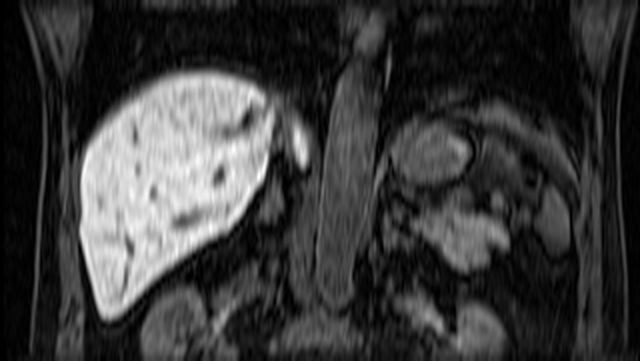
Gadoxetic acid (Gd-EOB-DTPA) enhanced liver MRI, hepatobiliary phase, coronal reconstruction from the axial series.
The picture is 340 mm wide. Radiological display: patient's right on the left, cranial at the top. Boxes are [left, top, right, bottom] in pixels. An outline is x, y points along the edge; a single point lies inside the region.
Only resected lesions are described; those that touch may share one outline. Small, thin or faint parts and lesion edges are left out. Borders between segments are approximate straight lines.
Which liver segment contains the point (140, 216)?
S6.
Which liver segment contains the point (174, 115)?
S7.
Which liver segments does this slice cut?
S1, S6 and S7.